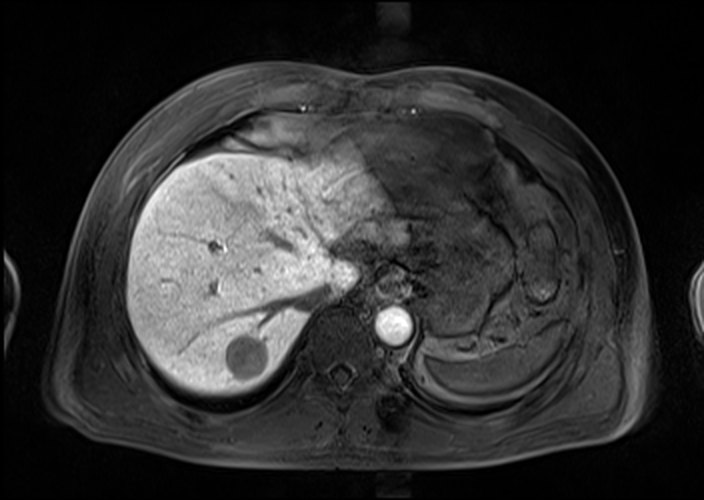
Preoperative liver MRI, hepatobiliary phase (gadoxetate), transverse slice.
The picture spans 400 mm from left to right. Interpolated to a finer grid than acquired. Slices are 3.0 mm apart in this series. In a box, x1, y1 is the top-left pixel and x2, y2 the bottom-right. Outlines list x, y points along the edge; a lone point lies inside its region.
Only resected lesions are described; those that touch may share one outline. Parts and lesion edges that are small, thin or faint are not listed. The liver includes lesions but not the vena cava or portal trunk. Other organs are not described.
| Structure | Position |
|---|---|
| liver | x1=128 y1=154 x2=381 y2=393 |
| spleen | outline 540,338 553,340 551,355 545,358 543,365 532,369 527,377 503,387 454,387 440,379 430,365 432,362 471,362 472,358 493,358 503,354 504,350 527,348 532,340 |
| liver lesion | x1=226 y1=334 x2=269 y2=379; measuring 27 mm on this slice; hypointense relative to the liver |